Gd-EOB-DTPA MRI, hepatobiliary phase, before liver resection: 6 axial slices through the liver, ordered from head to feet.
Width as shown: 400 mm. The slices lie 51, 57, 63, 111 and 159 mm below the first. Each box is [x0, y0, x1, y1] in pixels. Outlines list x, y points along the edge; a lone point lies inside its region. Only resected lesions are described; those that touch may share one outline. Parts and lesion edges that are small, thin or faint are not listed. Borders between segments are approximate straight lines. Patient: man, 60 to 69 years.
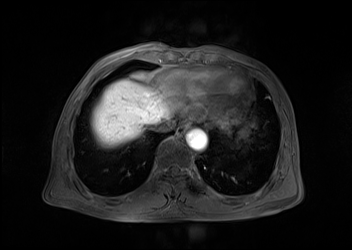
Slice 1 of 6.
Seen here: Couinaud segments II, IV, VII and VIII.
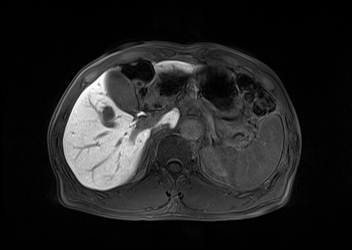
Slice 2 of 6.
Seen here: Couinaud segments I, III, IV, V and VII. Lesion at [102, 105, 114, 122], in Couinaud segment V, 21 mm across on this slice, hypointense relative to the liver.
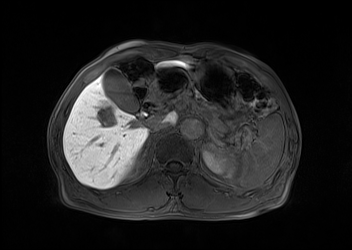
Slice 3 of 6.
Seen here: Couinaud segments I, III, V and VI. Lesion at [98, 106, 116, 123], lying in Couinaud segment V, longest diameter 25 mm here, darker than the surrounding parenchyma.
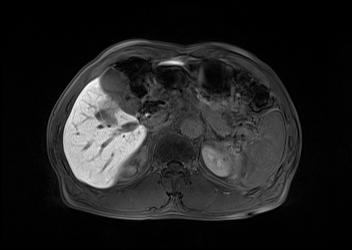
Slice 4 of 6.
Seen here: Couinaud segments III, V and VI. Lesion at outline 100,110 105,110 108,113 109,115 110,115 114,118 115,118 116,119 116,123 115,124 113,124 109,121 106,121 105,120 104,120 102,118 102,115 100,112, located in Couinaud segment V, measuring 24 mm on this slice, darker than the surrounding parenchyma.
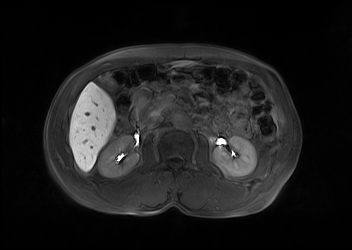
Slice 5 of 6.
Seen here: Couinaud segments V and VI.
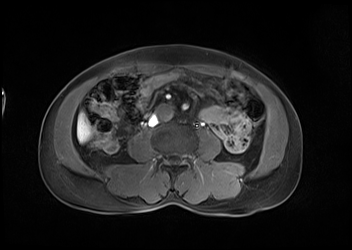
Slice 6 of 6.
Seen here: the liver.
Summary: lesion in Couinaud segment V, up to 25 mm across; later resected. Pathology after resection: hepatocellular carcinoma. Non-tumoral liver on pathology: fibrosis or cirrhosis.